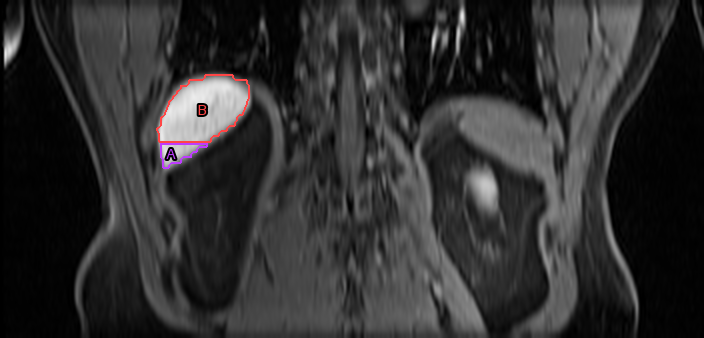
Preoperative liver MRI, hepatobiliary phase (gadoxetate), coronal reformatted image, with lettered outlines.
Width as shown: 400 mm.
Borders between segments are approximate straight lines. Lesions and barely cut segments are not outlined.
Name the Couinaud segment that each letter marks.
A: S6
B: S7